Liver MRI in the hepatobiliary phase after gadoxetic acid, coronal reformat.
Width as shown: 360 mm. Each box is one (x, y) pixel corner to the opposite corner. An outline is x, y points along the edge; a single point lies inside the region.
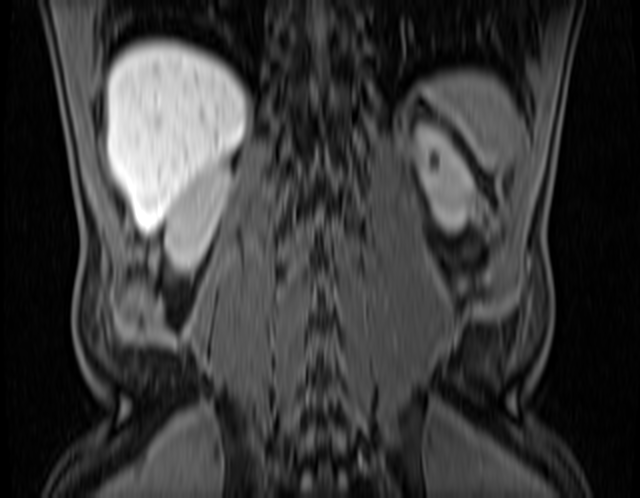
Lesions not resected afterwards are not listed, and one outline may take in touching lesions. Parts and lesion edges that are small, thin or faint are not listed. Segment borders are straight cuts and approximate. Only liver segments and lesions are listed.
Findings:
- Segment 6: (151, 168)
- Segment 7: (162, 86)
This slice passes through no resected lesion.